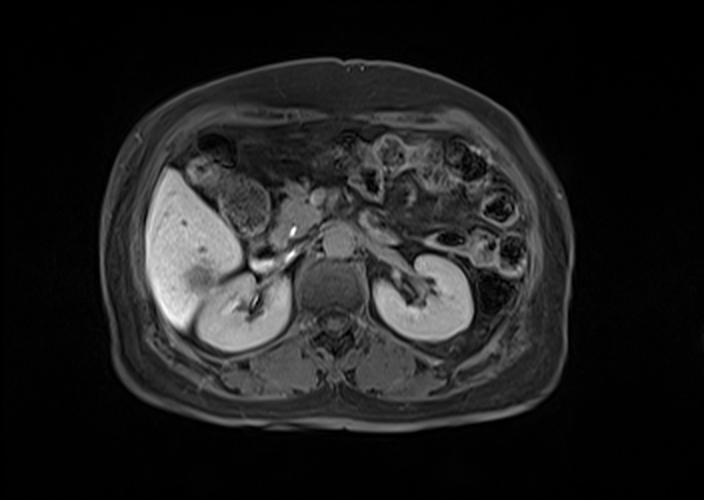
Gd-EOB-DTPA MRI, hepatobiliary phase, before liver resection, axial image.
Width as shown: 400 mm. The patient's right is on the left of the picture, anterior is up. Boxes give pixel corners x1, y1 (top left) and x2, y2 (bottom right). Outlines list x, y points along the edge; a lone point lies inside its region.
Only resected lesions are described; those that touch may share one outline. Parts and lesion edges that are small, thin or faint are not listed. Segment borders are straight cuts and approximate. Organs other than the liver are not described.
Segment V lies at (180, 227). Segment VI: (178, 286).
This slice passes through no resected lesion.